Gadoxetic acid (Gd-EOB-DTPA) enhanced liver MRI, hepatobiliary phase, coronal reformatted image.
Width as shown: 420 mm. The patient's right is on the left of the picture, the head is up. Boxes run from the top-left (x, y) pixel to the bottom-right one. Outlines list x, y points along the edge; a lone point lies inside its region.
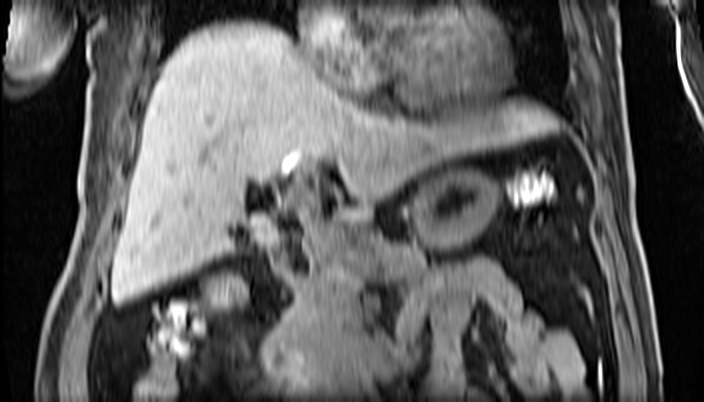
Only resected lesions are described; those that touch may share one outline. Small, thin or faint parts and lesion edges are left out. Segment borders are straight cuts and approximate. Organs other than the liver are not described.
Segment 1: (334, 206) to (373, 220). Segment 2 lies at outline 342,101 403,131 490,126 496,111 518,111 520,106 549,111 559,124 534,140 519,140 484,155 439,160 416,175 343,175 340,162 328,155 340,129 334,116. Segment 3 lies at (344, 176) to (407, 205). Segment 4 is seen at outline 251,30 276,30 321,89 341,101 327,159 279,165 264,180 250,180 274,169 252,139 260,126 240,119 256,109 246,91 264,74 250,53 254,46 240,38. Segment 5 is seen at (112, 165) to (273, 306). Segment 8 occupies outline 215,25 261,26 239,36 253,46 249,53 263,71 245,91 255,109 246,110 239,119 243,126 259,126 251,139 267,164 137,165 146,111 166,61 187,40.
This slice passes through no resected lesion.